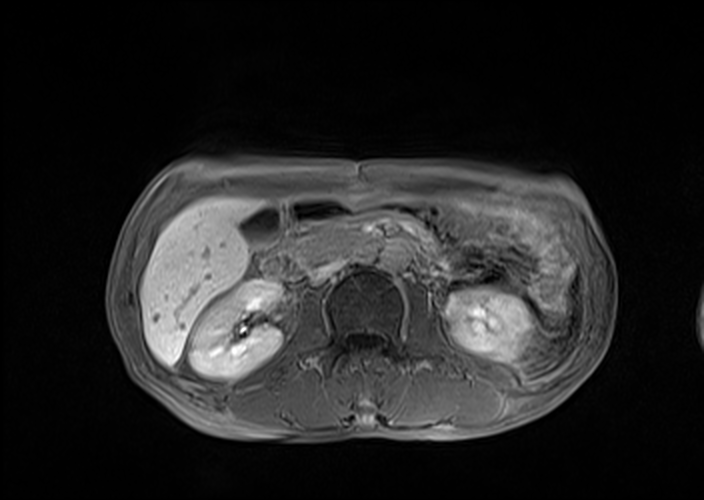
Gd-EOB-DTPA MRI, hepatobiliary phase, before liver resection, axial slice.
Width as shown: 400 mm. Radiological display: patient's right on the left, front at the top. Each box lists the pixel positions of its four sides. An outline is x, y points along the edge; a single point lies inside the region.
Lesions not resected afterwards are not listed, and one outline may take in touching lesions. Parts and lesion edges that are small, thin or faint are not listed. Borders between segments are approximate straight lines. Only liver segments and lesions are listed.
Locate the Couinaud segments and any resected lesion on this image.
Couinaud segment V is seen at outline (212, 196) (245, 198) (251, 210) (245, 219) (237, 222) (237, 233) (247, 242) (247, 265) (243, 275) (235, 280) (233, 287) (222, 291) (205, 307) (144, 321) (140, 299) (142, 270) (148, 267) (160, 232) (174, 216). Couinaud segment VI occupies outline (198, 308) (203, 311) (191, 326) (175, 365) (162, 365) (146, 341) (144, 322).
No resected lesion lies on this slice.